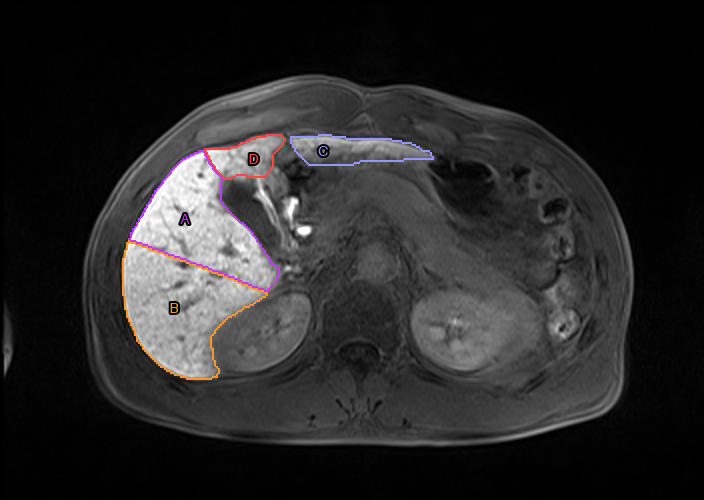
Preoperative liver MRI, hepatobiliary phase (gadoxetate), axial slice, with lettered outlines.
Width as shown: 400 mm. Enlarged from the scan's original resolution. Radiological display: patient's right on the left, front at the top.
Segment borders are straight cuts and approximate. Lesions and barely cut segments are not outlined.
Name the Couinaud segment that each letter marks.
A: segment V (right anterior section, inferior)
B: segment VI (right posterior section, inferior)
C: segment III (left lateral section, inferior)
D: segment IV (left medial section)